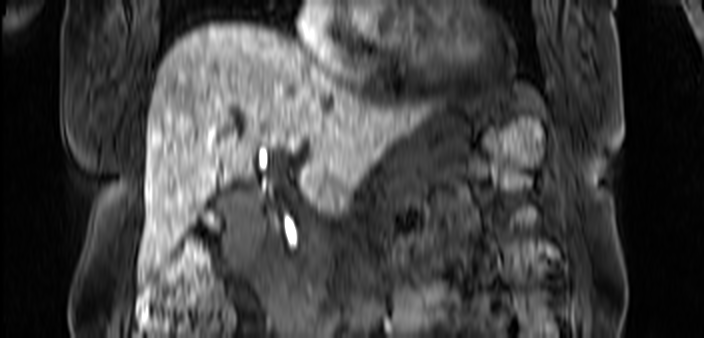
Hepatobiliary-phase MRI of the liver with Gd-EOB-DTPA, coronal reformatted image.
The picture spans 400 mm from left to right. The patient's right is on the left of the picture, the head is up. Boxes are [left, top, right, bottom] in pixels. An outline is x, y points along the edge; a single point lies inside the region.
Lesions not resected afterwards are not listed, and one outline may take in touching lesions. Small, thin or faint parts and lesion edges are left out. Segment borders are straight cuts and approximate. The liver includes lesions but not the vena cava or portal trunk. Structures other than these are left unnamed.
{"liver": "outline 205,21 274,26 322,63 325,74 367,100 384,100 387,106 444,100 445,109 396,142 338,216 325,216 302,194 298,163 257,163 256,179 234,179 203,202 197,225 139,284 152,85 160,59 176,38"}
No lesion that was later resected is cut by this slice.